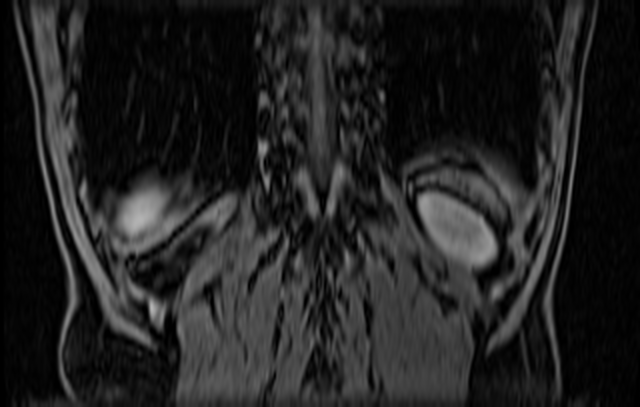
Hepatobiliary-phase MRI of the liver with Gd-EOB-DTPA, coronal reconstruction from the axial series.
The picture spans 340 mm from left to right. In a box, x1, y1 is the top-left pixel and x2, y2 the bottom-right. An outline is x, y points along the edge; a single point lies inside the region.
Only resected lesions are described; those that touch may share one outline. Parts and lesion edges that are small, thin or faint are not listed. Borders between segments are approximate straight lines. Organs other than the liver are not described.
{"Couinaud segment VI": "(138, 213)"}
No resected lesion lies on this slice.